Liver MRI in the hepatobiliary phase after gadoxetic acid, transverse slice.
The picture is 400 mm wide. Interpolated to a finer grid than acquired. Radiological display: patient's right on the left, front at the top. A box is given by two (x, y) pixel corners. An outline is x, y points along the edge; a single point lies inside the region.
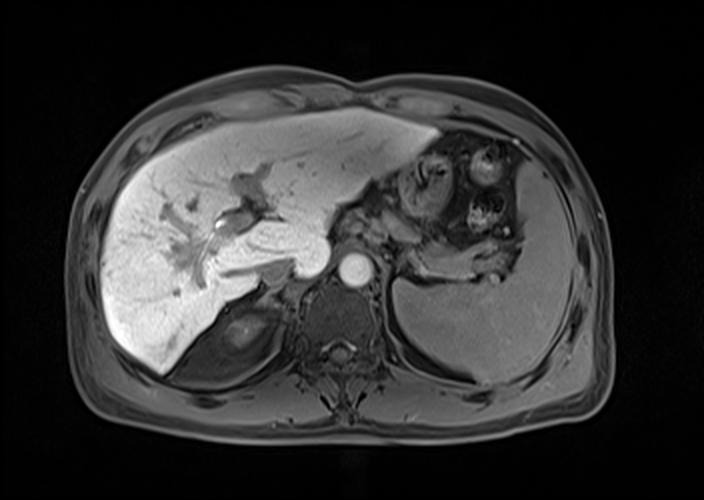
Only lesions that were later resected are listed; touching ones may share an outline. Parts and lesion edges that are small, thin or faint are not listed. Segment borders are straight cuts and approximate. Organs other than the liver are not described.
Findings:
- S1: (276, 241)
- S2: (319, 159)
- S4: (201, 167)
- S7: (155, 318)
- S8: (155, 229)